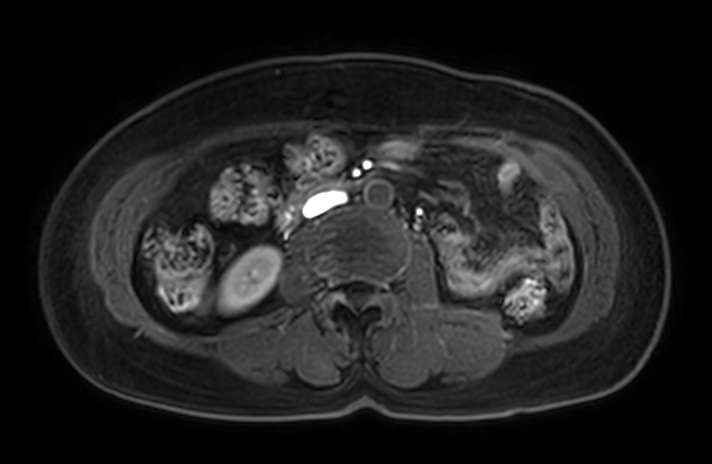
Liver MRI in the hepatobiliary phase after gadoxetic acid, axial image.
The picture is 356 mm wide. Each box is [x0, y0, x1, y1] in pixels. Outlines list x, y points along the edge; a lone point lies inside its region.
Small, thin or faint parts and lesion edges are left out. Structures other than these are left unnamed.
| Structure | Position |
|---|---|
| right paraspinal musculature | outline 306,310 313,314 316,330 331,320 349,340 349,365 343,366 337,383 310,385 293,371 289,383 260,383 238,373 220,357 226,344 260,332 283,332 |
| left paraspinal musculature | outline 424,314 435,314 452,328 507,344 505,357 485,377 477,379 452,381 447,371 432,371 421,385 413,387 386,381 378,371 380,338 394,324 405,326 |